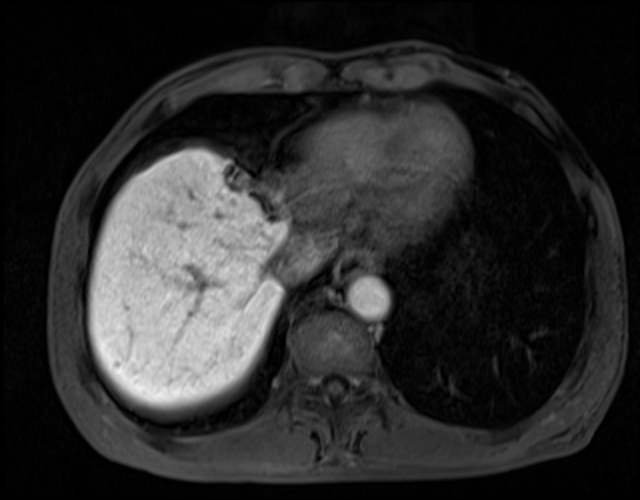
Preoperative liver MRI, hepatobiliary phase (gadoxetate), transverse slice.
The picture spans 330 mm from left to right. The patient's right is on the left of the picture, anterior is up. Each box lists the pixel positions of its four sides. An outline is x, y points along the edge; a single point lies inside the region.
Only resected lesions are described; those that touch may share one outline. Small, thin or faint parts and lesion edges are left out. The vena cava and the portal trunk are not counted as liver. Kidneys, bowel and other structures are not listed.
{"liver": "left=88, top=146, right=291, bottom=411"}